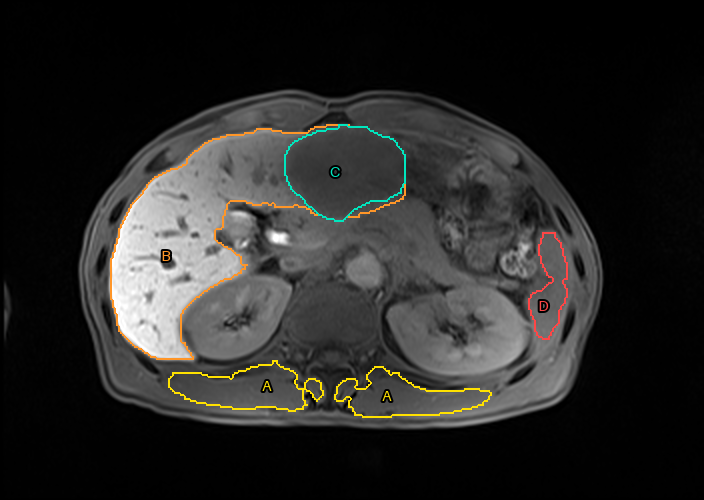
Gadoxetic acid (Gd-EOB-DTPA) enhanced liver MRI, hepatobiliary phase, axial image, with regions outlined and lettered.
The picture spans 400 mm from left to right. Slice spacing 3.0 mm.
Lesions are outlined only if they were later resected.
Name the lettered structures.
A: back muscle group (paraspinal)
B: liver
C: lesion (later resected)
D: spleen